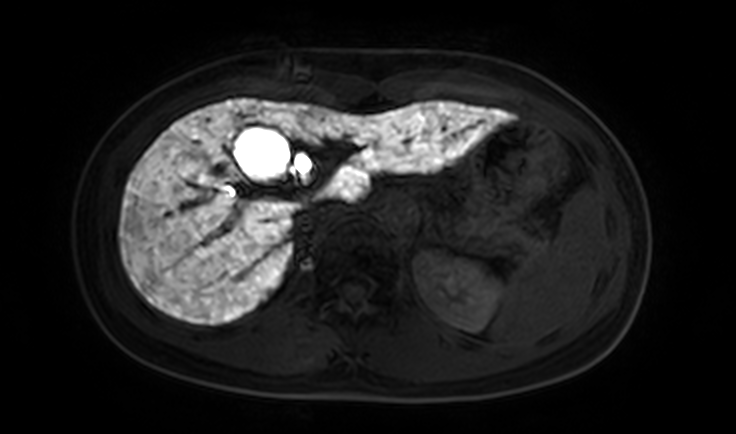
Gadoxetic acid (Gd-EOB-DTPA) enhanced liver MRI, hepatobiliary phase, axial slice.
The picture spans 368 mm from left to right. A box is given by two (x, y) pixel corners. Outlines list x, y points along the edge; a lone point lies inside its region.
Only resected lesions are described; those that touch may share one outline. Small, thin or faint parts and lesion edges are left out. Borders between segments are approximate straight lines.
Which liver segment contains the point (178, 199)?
Segment V.
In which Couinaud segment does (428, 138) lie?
Segment III.
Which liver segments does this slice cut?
Segments I, III, IV, V and VI.